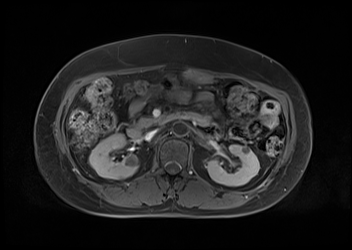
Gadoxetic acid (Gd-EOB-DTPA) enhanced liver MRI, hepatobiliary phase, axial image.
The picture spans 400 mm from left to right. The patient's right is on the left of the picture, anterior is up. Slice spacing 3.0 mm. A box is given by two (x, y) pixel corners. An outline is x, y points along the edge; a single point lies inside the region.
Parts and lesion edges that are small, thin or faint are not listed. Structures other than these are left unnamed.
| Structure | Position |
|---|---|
| right paraspinal muscle group (erector spinae) | outline (148, 177) (154, 179) (156, 182) (163, 180) (168, 183) (168, 186) (163, 193) (164, 198) (159, 203) (148, 204) (142, 202) (140, 204) (123, 204) (111, 201) (104, 193) (108, 188) (118, 187) (126, 190) (132, 184) |
| left paraspinal muscle group (erector spinae) | outline (189, 181) (201, 183) (211, 189) (219, 198) (221, 198) (226, 193) (237, 193) (242, 196) (242, 199) (238, 203) (223, 206) (203, 207) (198, 205) (183, 205) (178, 202) (175, 183) (181, 182) (185, 186) |